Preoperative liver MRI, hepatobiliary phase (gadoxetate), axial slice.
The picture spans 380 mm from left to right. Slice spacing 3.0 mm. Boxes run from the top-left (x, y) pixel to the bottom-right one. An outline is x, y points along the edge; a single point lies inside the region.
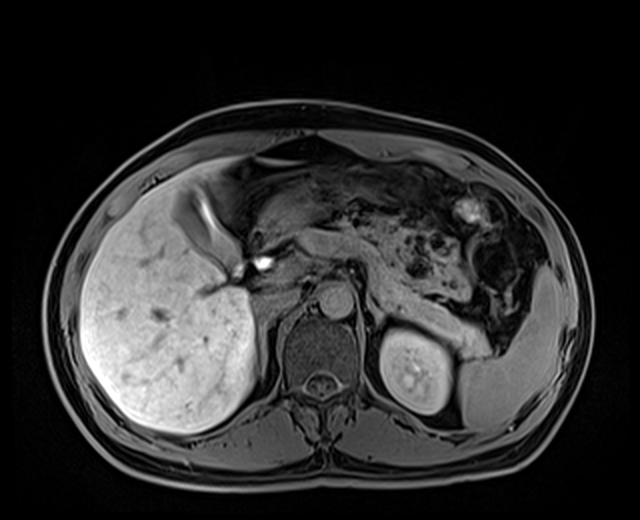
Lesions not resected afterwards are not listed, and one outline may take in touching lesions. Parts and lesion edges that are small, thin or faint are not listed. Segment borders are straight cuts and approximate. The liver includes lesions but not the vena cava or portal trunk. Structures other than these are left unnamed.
The liver lies at (80, 158) to (253, 433). The spleen is seen at outline 542,268 553,274 559,292 559,333 549,371 503,425 495,429 472,429 464,415 462,372 466,366 485,364 486,360 506,355 516,332 522,329 528,308 532,307 536,276. The right paraspinal muscle group (erector spinae) occupies (192, 410) to (317, 467). Left paraspinal muscle group (erector spinae): (330, 406) to (455, 463).
No resected lesion lies on this slice.